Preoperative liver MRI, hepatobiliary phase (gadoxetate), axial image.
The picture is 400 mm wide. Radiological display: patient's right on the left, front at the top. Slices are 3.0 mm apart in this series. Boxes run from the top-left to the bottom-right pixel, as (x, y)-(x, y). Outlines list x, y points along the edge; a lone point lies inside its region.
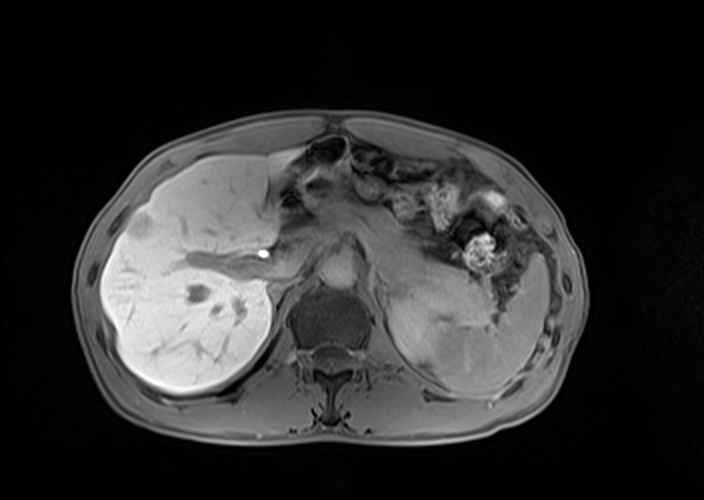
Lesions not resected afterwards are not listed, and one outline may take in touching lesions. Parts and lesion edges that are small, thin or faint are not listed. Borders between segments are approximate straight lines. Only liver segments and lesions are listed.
Findings:
- Segment III: outline (286, 150) (295, 150) (297, 155) (285, 166) (285, 169) (277, 177) (270, 177) (270, 172) (268, 171) (268, 156) (277, 154) (278, 152) (285, 152)
- Segment IV: outline (212, 156) (267, 158) (269, 179) (263, 209) (273, 222) (273, 239) (267, 245) (257, 249) (242, 245) (172, 179) (192, 164)
- Segment V: outline (166, 180) (173, 180) (234, 240) (251, 250) (236, 253) (235, 261) (225, 275) (240, 282) (261, 280) (265, 287) (102, 297) (100, 286) (104, 268) (118, 238) (128, 227) (130, 216) (147, 204) (154, 190)
- Segment VI: outline (256, 288) (265, 288) (271, 308) (269, 329) (259, 347) (229, 377) (203, 389) (181, 393) (168, 391) (144, 379) (126, 365) (118, 351) (118, 330) (102, 301) (102, 298) (118, 296)
- Lesion: outline (136, 212) (145, 212) (151, 218) (151, 233) (143, 241) (132, 239) (128, 233) (128, 220); lying in segment V; longest diameter 18 mm here